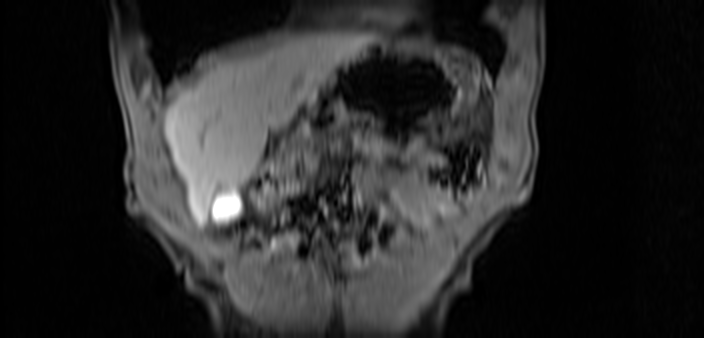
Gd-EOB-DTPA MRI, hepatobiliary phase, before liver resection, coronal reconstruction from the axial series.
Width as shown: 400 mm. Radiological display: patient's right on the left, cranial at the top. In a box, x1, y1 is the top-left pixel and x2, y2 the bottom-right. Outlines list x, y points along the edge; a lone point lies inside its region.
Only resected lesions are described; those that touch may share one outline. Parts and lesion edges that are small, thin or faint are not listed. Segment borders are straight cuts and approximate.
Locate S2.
Outline 311,32 368,32 373,40 362,52 357,52 346,62 339,62 312,94 282,94 298,37 308,37.
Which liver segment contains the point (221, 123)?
S4.
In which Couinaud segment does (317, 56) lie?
S2.
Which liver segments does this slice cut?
S2, S3, S4 and S5.